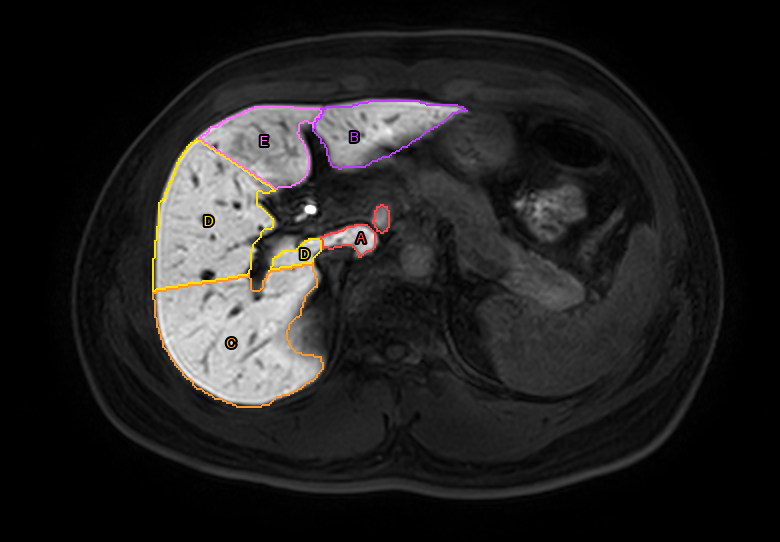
Liver MRI in the hepatobiliary phase after gadoxetic acid, transverse slice, with regions outlined and lettered.
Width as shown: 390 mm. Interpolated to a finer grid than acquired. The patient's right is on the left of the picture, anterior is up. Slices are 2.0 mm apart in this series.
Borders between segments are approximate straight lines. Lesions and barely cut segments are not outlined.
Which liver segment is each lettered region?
A: S1
B: S3
C: S6
D: S5
E: S4